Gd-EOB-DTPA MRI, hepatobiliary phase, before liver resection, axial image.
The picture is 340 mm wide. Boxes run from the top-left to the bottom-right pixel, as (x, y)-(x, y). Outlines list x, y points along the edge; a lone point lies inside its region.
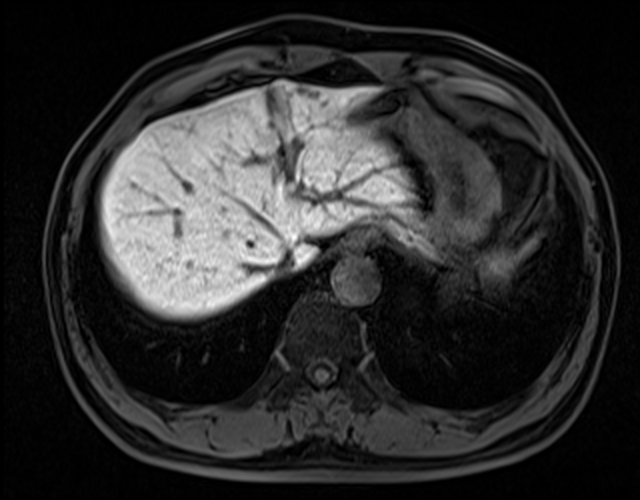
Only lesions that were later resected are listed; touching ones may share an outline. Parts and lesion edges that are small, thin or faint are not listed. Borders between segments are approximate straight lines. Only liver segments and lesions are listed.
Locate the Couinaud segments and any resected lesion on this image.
Couinaud segment I is seen at outline (300, 242) (311, 244) (319, 250) (319, 253) (303, 267) (298, 267) (296, 265) (296, 258) (292, 255) (292, 250). Couinaud segment II occupies outline (294, 82) (334, 88) (362, 84) (397, 86) (366, 99) (351, 114) (351, 119) (393, 144) (401, 156) (417, 213) (433, 248) (431, 259) (377, 225) (348, 225) (335, 233) (310, 237). Couinaud segment IV is seen at outline (282, 80) (293, 80) (309, 234) (295, 247) (214, 181) (154, 123). Couinaud segment VII lies at outline (112, 268) (271, 268) (273, 275) (245, 297) (205, 317) (170, 321) (152, 315) (136, 303) (120, 287). Couinaud segment VIII occupies outline (150, 124) (155, 124) (214, 182) (291, 244) (277, 265) (114, 267) (108, 261) (98, 225) (102, 180) (122, 150). The focal liver lesion lies at outline (298, 88) (321, 88) (325, 92) (325, 97) (321, 101) (318, 101) (317, 99) (298, 99) (294, 95) (294, 92), in Couinaud segment II, measuring 17 mm on this slice.